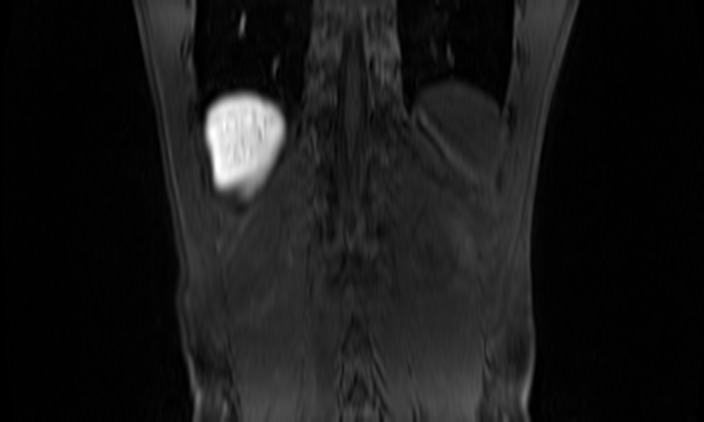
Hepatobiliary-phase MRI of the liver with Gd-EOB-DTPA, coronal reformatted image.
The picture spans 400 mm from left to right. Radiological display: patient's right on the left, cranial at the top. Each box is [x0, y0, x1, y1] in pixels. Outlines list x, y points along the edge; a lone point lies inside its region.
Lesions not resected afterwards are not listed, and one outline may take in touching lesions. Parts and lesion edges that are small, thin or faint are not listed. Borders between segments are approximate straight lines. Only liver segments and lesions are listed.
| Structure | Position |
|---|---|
| Couinaud segment VI | [214, 174, 261, 194] |
| Couinaud segment VII | [202, 95, 287, 173] |
No resected lesion lies on this slice.